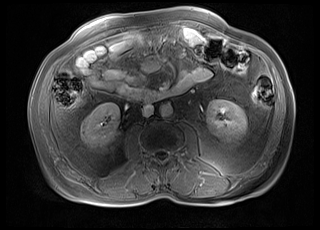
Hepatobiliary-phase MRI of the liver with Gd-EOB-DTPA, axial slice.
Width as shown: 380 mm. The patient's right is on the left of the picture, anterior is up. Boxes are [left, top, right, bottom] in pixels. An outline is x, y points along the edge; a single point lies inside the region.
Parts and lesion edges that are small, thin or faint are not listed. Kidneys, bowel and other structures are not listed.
Right paraspinal muscle group: [96, 166, 156, 197]. The left paraspinal muscle group is seen at [166, 164, 227, 197].